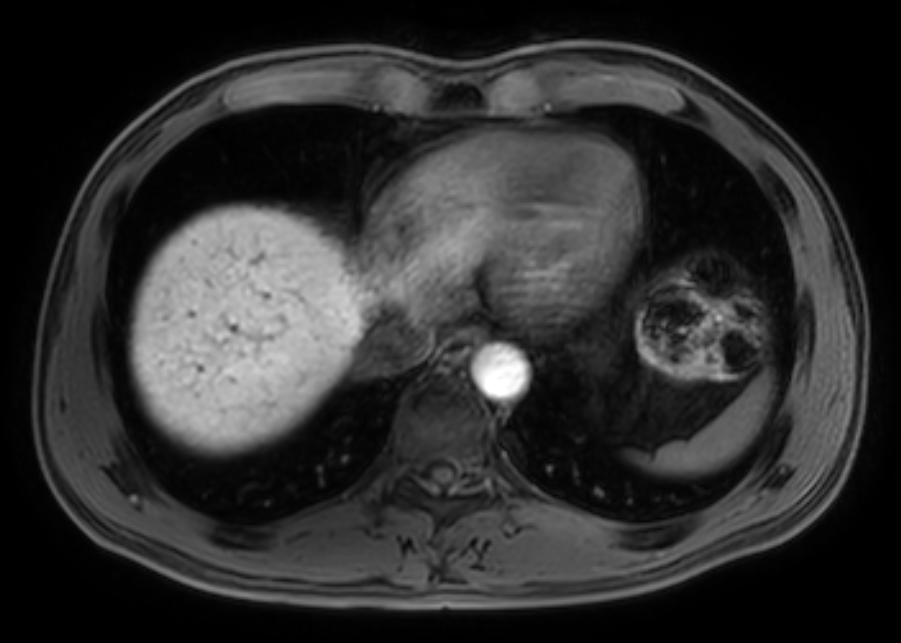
Gd-EOB-DTPA MRI, hepatobiliary phase, before liver resection: 7 axial images, cranial to caudal.
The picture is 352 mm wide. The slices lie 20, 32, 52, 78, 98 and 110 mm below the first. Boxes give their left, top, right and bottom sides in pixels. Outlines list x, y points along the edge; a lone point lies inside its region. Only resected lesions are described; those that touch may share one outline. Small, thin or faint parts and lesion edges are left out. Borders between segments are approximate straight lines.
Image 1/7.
Cuts segments IV, VII and VIII.
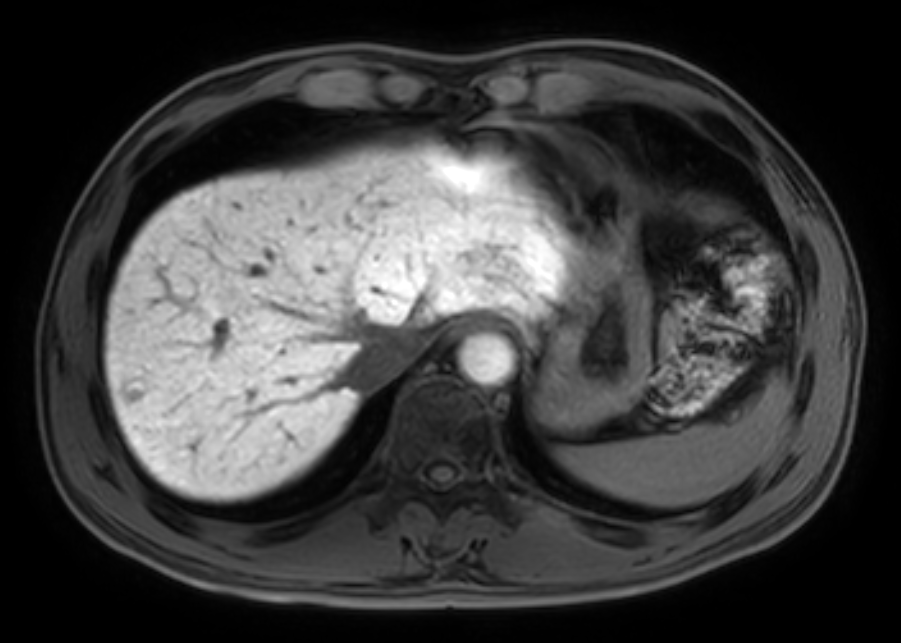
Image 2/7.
Cuts segments II, IV, VII and VIII. Liver lesion at left=458, top=248, right=530, bottom=296, located in segment II, measuring 30 mm on this slice.
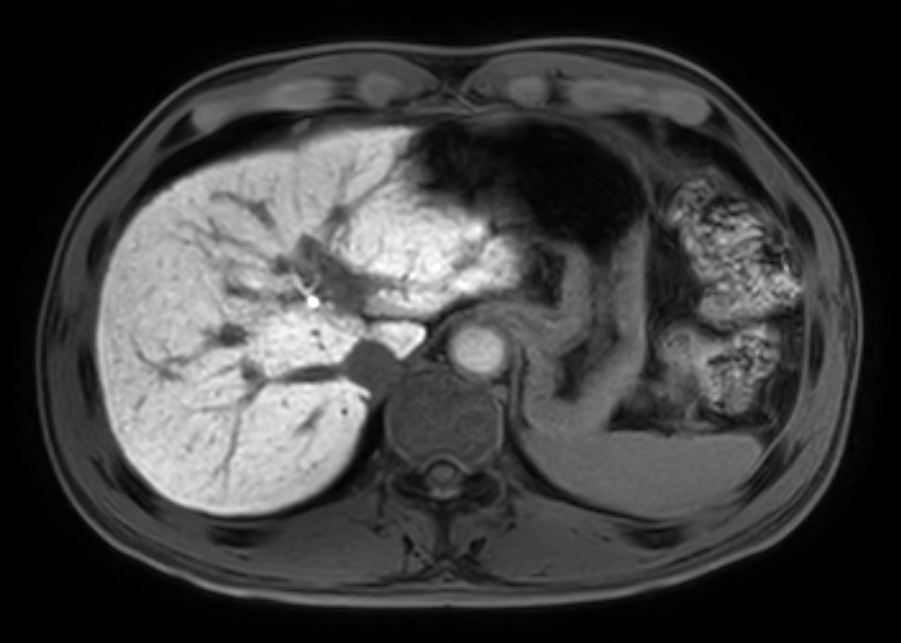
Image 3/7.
Cuts segments I, II, IV, VII and VIII.
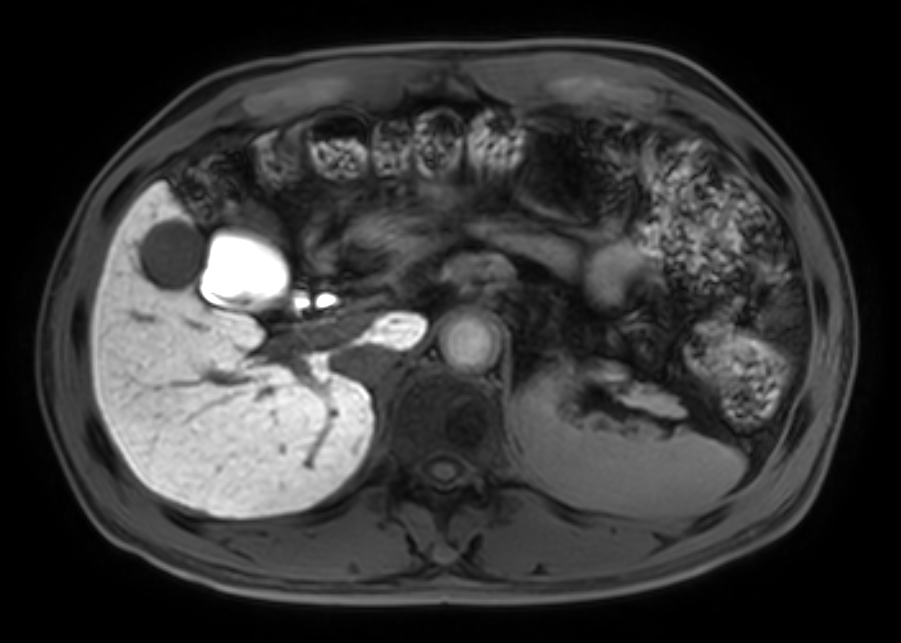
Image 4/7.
Cuts segments I, IV, V and VI.
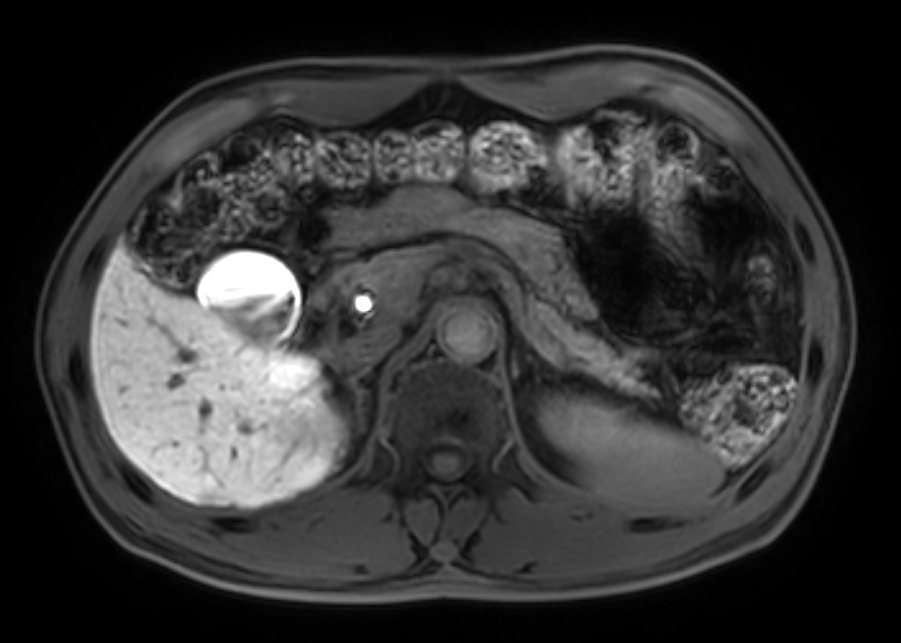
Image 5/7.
Cuts segments V and VI.
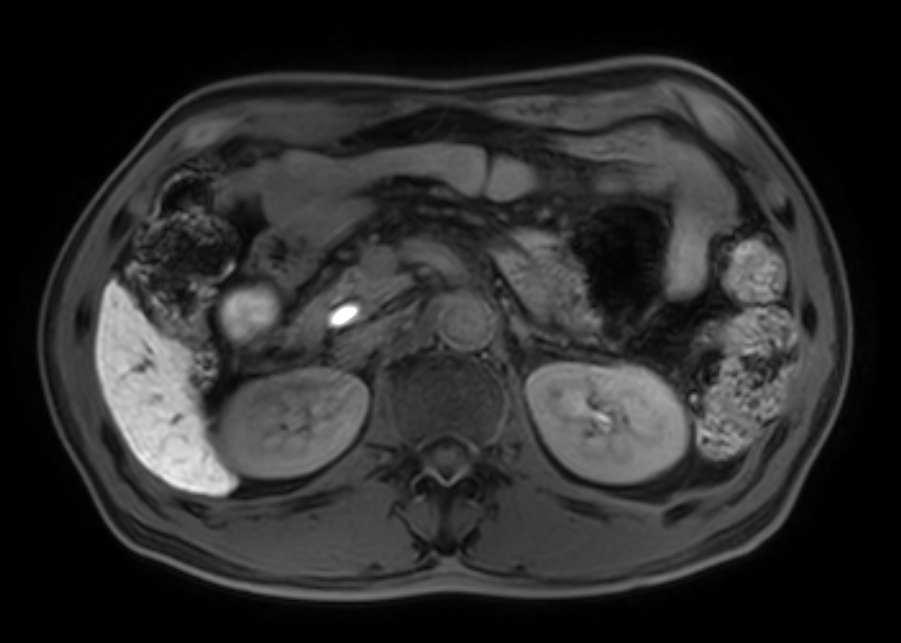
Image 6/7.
Cuts the liver.
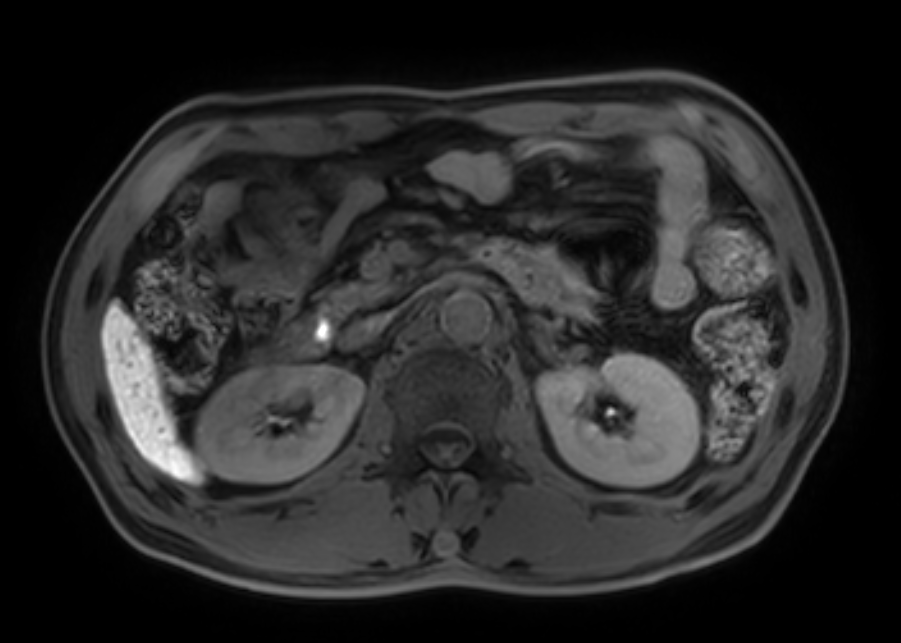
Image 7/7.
Cuts the liver.
Summary: liver lesion in segment II, up to 30 mm across; later resected. Pathology result on record: hepatocellular carcinoma. Pathology of the surrounding liver: fibrosis or cirrhosis.